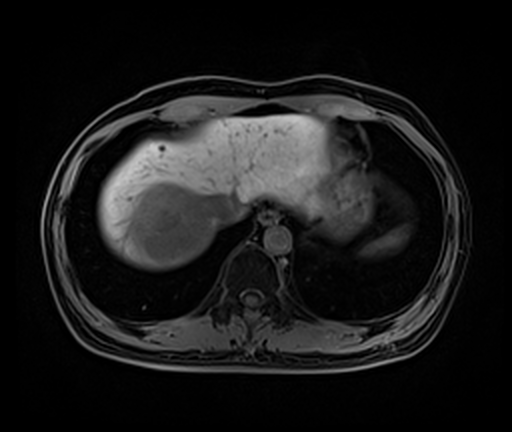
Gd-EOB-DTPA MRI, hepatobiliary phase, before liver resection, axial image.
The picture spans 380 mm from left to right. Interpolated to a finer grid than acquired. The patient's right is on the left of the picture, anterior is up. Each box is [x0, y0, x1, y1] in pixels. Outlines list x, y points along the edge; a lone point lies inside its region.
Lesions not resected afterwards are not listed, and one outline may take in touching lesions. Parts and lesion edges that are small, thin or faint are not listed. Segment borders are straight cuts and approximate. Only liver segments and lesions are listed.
Segment 2 occupies [236, 114, 331, 215]. Segment 4 occupies outline 224,118 235,118 247,201 242,201 235,193 218,191 192,139 208,122. Segment 7: outline 102,198 200,214 215,214 215,231 211,241 195,257 173,267 146,267 124,257 110,245 100,219. Segment 8 lies at outline 184,140 193,140 219,192 205,198 205,201 213,206 213,213 102,197 104,186 110,176 140,144. The focal liver lesion lies at [122, 188, 215, 267], lying in segment 7, partly also segment 8, measuring 75 mm on this slice, darker than the surrounding parenchyma.